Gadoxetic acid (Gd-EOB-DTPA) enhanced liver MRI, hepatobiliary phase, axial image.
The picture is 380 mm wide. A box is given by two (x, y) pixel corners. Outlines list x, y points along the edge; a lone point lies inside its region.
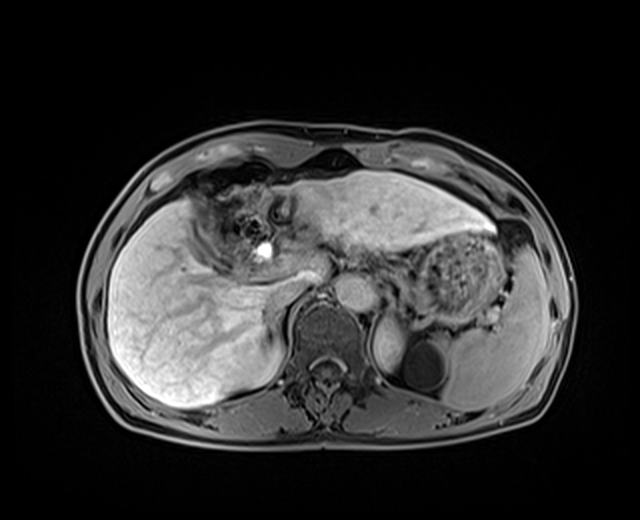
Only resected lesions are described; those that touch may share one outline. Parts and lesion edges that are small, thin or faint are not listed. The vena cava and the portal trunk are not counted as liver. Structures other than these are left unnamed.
The liver is seen at box (106, 198)-(277, 407) and box (272, 170)-(497, 251) and point (314, 269). The spleen occupies outline (522, 252) (529, 252) (535, 258) (545, 286) (547, 323) (539, 353) (525, 375) (503, 397) (485, 405) (454, 407) (446, 399) (454, 348) (468, 334) (485, 338) (498, 331) (512, 299) (512, 290) (516, 289) (520, 271) (518, 256).
No resected lesion lies on this slice.